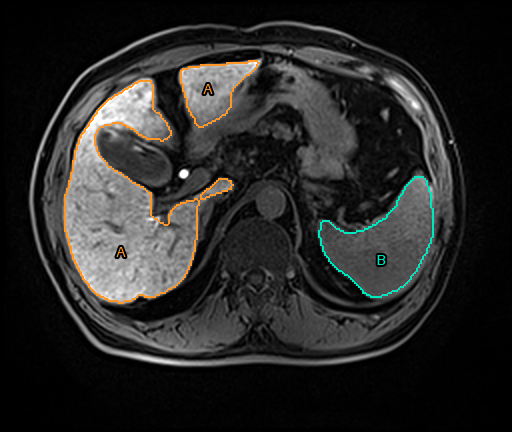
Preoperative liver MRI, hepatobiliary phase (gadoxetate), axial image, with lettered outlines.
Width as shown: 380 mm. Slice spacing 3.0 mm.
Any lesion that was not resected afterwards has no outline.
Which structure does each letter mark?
A: liver
B: spleen